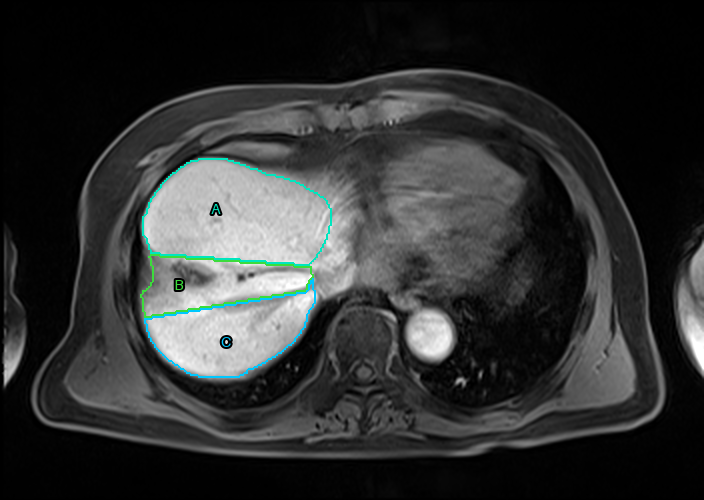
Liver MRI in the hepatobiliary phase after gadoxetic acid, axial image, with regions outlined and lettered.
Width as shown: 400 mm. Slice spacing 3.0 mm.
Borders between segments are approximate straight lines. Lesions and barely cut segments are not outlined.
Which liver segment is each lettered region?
A: segment 4
B: segment 8
C: segment 7